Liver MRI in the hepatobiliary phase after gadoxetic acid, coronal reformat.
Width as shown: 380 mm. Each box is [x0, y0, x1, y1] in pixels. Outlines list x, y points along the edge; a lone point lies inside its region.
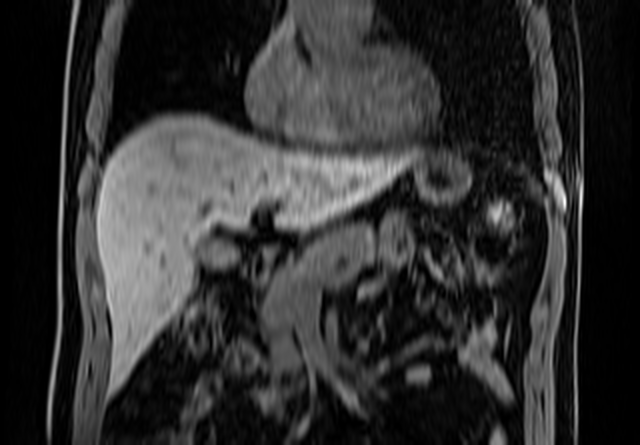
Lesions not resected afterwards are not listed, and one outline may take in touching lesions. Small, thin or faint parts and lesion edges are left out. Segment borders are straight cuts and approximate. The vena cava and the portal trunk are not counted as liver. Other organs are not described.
The liver lies at outline 159,116 210,116 277,152 306,152 309,157 412,152 413,160 368,201 357,201 343,216 329,216 318,227 277,227 278,201 253,206 246,227 210,227 191,254 189,291 119,388 110,388 112,319 98,246 98,203 116,147.